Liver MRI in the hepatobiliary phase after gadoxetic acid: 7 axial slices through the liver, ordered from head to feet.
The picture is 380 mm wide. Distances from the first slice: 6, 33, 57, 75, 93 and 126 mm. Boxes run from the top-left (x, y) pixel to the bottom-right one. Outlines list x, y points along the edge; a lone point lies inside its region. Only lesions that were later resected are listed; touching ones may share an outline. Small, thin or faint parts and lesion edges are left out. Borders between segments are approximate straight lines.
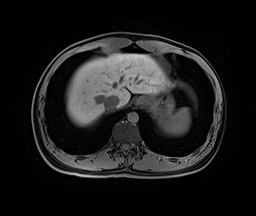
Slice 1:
Seen here: segments 1, 2, 4, 7 and 8.
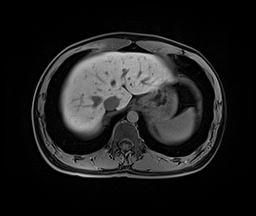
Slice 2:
Seen here: segments 1, 2, 4, 7 and 8.
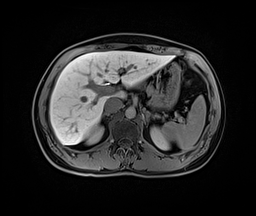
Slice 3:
Seen here: segments 1, 3, 4, 5 and 6.
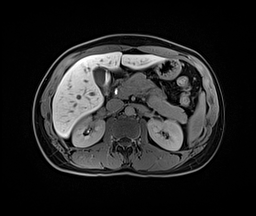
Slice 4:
Seen here: segments 3, 4, 5 and 6.
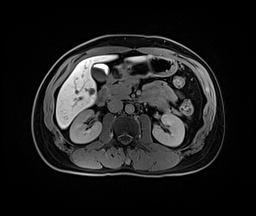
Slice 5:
Seen here: segments 3, 4, 5 and 6. Focal liver lesion at (88, 88) to (94, 95), in segment 5, longest diameter 13 mm here, darker than the surrounding parenchyma.
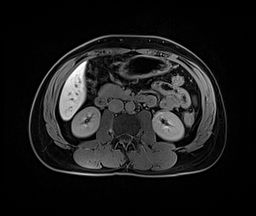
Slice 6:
Seen here: the liver.
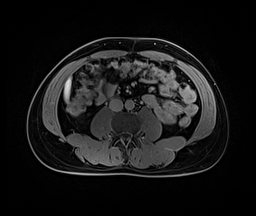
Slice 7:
Seen here: the liver.
Impression: focal liver lesion in segment 5, up to 13 mm across; later resected. Pathology after resection: hepatocellular carcinoma. Pathology of the surrounding liver: fibrosis or cirrhosis.